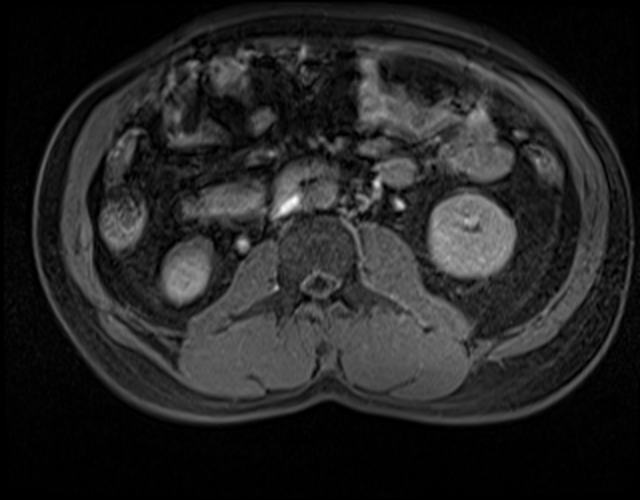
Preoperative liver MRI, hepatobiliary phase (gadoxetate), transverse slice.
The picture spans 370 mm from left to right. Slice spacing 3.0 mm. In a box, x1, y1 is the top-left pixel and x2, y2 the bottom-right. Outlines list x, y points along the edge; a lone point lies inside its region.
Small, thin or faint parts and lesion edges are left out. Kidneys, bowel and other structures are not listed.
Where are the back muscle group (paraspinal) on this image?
The right back muscle group (paraspinal) lies at x1=180 y1=312 x2=317 y2=397. The left back muscle group (paraspinal) lies at x1=336 y1=312 x2=469 y2=399.